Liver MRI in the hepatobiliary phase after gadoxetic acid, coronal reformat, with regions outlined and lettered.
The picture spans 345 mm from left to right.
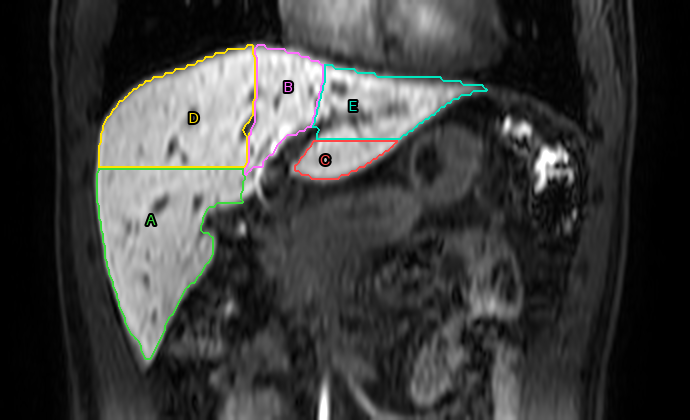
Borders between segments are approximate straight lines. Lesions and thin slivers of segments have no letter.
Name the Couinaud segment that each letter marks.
A: segment V (right anterior section, inferior)
B: segment IV (left medial section)
C: segment III (left lateral section, inferior)
D: segment VIII (right anterior section, superior)
E: segment II (left lateral section, superior)